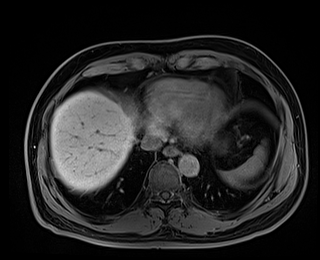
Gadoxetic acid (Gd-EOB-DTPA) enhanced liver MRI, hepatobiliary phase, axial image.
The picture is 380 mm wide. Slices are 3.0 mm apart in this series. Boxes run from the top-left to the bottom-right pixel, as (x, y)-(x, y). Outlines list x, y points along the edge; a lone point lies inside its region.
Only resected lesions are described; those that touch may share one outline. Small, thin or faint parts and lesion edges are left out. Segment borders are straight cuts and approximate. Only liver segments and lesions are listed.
Segment IV (left medial section) is seen at outline (86, 91) (99, 93) (121, 107) (132, 121) (133, 128) (131, 138) (62, 106) (72, 96). Segment VII (right posterior section, superior) lies at outline (124, 155) (126, 155) (124, 160) (116, 172) (104, 184) (93, 189) (75, 189) (66, 184) (60, 176) (60, 175). Segment VIII (right anterior section, superior): outline (61, 106) (130, 138) (131, 143) (126, 154) (59, 174) (52, 154) (51, 129) (54, 115).
No lesion that was later resected is cut by this slice.